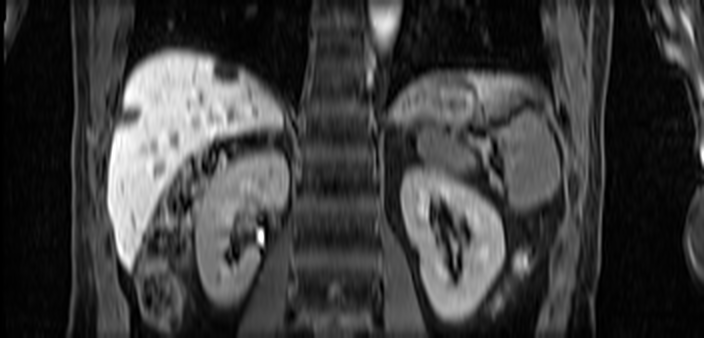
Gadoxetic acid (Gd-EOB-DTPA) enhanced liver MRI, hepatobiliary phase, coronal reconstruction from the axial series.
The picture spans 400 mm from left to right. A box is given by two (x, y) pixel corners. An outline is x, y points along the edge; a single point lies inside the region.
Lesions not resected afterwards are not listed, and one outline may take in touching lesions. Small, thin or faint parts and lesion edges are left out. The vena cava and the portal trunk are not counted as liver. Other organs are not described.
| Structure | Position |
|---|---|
| liver | outline (155, 53) (202, 53) (238, 63) (275, 96) (283, 125) (278, 131) (245, 131) (193, 152) (161, 191) (141, 233) (145, 246) (125, 274) (106, 209) (112, 138) (122, 120) (116, 107) (128, 75) |
| spleen | (418, 132)-(471, 168) and (506, 111)-(559, 205) |
No resected lesion lies on this slice.